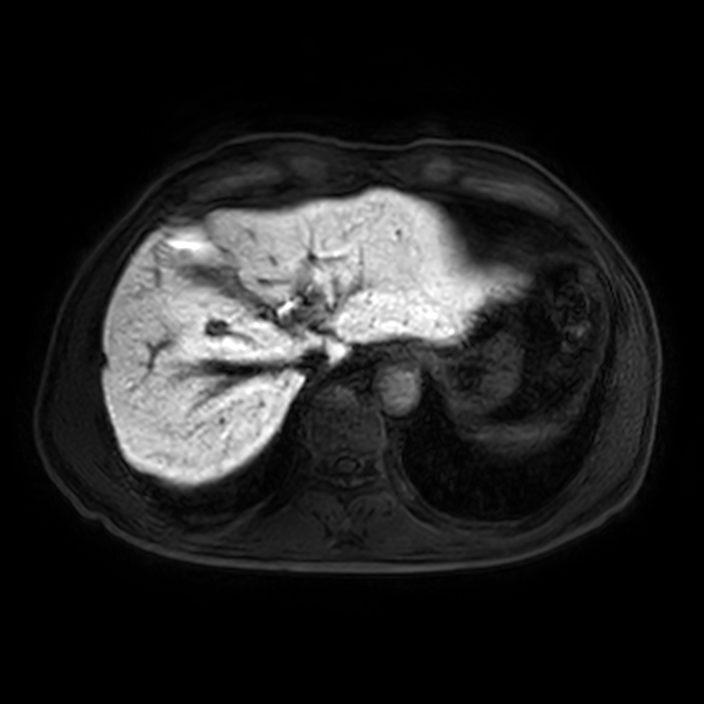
Hepatobiliary-phase MRI of the liver with Gd-EOB-DTPA, axial image.
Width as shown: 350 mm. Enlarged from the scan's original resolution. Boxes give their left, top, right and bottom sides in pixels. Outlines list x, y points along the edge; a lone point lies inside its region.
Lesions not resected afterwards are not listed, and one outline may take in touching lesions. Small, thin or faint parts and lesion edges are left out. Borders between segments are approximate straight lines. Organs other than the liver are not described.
Segment I is seen at outline (306, 334) (335, 334) (347, 340) (351, 345) (345, 357) (339, 361) (330, 361) (321, 347) (304, 347). Segment II is seen at outline (370, 190) (393, 190) (433, 206) (449, 226) (457, 263) (507, 270) (517, 280) (515, 291) (482, 303) (449, 341) (394, 333) (350, 343) (336, 335) (328, 323) (332, 308) (310, 283) (290, 210). Segment IV is seen at outline (222, 210) (289, 210) (301, 238) (309, 281) (277, 301) (264, 301) (236, 287) (218, 261) (218, 246) (210, 231) (212, 216). Segment VII is seen at outline (274, 364) (285, 364) (303, 381) (267, 441) (227, 473) (199, 483) (178, 483) (136, 467) (124, 455) (104, 386) (136, 380) (177, 382) (218, 370). Segment VIII lies at outline (140, 250) (151, 250) (164, 264) (192, 282) (223, 292) (256, 318) (299, 336) (303, 351) (285, 363) (218, 369) (177, 381) (136, 379) (104, 385) (108, 367) (104, 351) (108, 310) (124, 272).
No resected lesion lies on this slice.